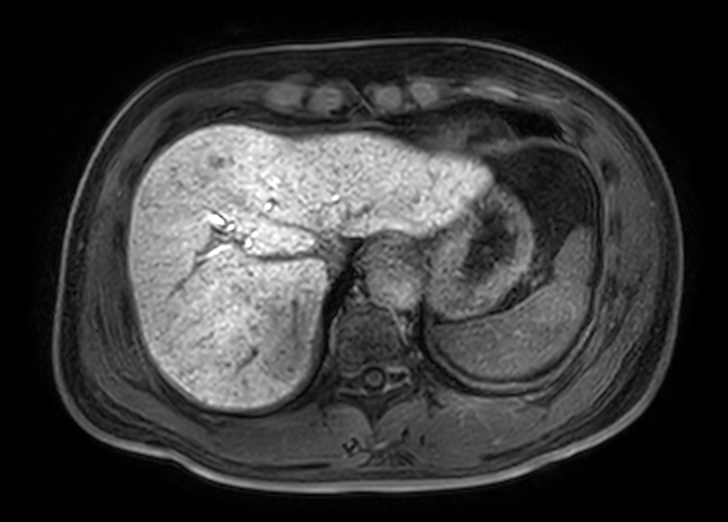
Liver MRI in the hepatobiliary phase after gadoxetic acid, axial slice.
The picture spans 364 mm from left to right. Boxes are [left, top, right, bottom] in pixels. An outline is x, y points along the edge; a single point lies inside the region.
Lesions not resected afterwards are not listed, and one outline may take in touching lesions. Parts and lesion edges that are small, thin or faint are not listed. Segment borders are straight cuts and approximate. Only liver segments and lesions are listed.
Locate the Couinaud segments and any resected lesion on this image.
Segment II lies at (356, 184). Segment IV: (262, 167). Segment VII lies at (240, 335). Segment VIII: (174, 214).